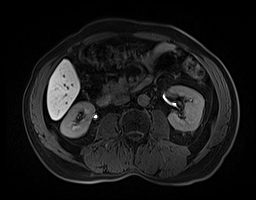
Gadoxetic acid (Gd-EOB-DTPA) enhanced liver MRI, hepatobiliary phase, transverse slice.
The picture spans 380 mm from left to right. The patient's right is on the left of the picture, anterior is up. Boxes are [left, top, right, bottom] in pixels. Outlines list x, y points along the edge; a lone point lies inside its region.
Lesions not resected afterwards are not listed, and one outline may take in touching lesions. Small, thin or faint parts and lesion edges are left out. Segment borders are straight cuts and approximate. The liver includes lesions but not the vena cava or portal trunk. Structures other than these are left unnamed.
{"liver": "[47, 60, 79, 119]", "right back muscle group (paraspinal)": "[84, 144, 129, 172]", "left back muscle group (paraspinal)": "[134, 144, 186, 177]"}
This slice passes through no resected lesion.